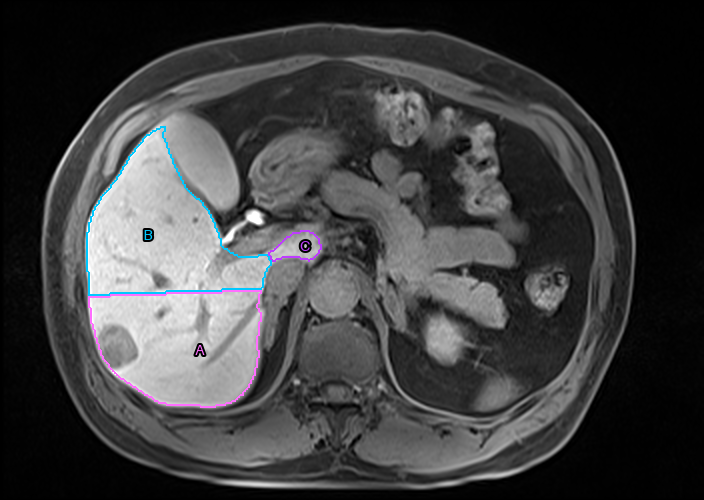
Hepatobiliary-phase MRI of the liver with Gd-EOB-DTPA, axial image, with regions outlined and lettered.
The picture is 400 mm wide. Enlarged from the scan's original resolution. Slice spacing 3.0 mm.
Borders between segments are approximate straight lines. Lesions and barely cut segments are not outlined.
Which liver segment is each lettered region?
A: Couinaud segment VI
B: Couinaud segment V
C: Couinaud segment I